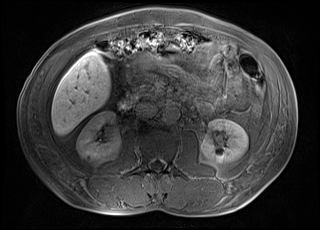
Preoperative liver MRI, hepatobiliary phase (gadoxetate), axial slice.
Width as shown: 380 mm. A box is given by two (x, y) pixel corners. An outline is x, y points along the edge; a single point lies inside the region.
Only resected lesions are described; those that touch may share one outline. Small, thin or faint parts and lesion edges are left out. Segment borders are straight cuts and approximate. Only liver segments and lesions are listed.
Anatomy and findings:
- Segment V (right anterior section, inferior): (89, 78)
- Segment VI (right posterior section, inferior): (67, 112)
This slice passes through no resected lesion.